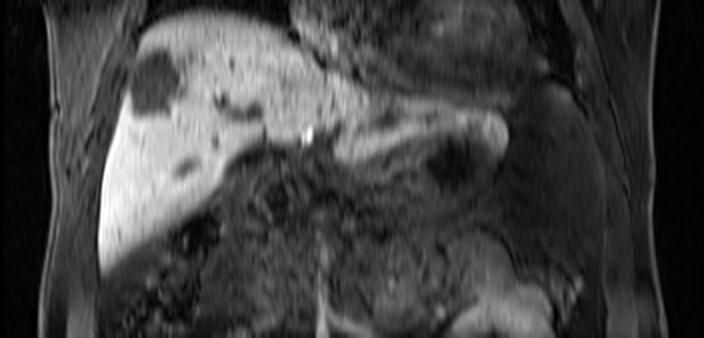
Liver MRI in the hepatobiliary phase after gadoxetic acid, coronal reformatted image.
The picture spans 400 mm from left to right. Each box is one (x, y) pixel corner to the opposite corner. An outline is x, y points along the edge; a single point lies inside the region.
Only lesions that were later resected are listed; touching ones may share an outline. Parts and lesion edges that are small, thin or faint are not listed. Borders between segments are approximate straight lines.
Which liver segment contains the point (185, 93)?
Segment VIII.
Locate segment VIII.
Outline 177,16 236,16 259,27 235,38 235,51 257,70 243,83 267,96 243,117 245,141 256,152 108,152 128,64 138,56 142,38 153,26 174,21.
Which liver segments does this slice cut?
Segments II, III, IV, V and VIII.
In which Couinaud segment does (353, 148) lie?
Segment III.
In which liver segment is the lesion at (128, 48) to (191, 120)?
Segment VIII.
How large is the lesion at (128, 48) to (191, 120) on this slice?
About 51 mm.
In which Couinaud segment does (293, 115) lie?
Segment IV.
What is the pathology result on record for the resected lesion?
Hepatocellular carcinoma.